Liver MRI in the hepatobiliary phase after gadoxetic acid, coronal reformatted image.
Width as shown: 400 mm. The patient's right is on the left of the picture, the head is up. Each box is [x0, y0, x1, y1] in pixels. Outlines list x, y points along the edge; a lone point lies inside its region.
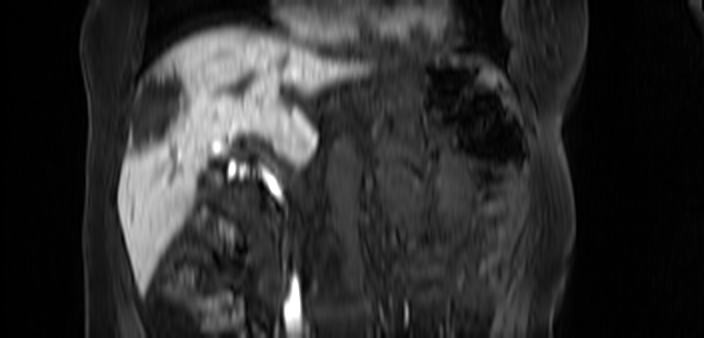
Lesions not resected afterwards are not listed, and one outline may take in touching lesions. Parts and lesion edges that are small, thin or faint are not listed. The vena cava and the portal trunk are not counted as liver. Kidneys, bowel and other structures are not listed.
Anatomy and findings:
- Liver: outline 205,26 252,26 280,42 285,53 312,53 329,63 366,63 367,72 343,73 319,83 312,94 301,94 296,83 281,85 281,104 300,106 319,138 302,168 278,157 258,131 243,131 207,152 189,215 181,217 183,225 141,295 118,209 126,107 146,70 181,37
- Hepatic lesion: [128, 69, 185, 147]; longest diameter 52 mm here; hypointense to the surrounding liver